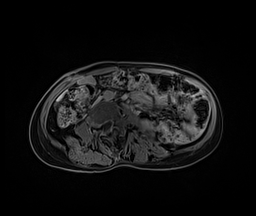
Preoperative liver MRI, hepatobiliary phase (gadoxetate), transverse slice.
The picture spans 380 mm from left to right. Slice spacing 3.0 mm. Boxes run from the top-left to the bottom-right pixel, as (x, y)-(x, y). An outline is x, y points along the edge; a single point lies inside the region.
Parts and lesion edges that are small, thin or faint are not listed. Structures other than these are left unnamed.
The right paraspinal muscle group (erector spinae) is seen at outline (102, 144) (107, 146) (112, 154) (112, 156) (108, 154) (106, 156) (111, 160) (109, 164) (84, 164) (78, 161) (73, 162) (69, 157) (69, 151) (72, 148) (83, 146) (93, 152) (96, 151) (101, 153) (100, 145). The left paraspinal muscle group (erector spinae) lies at outline (133, 130) (140, 138) (149, 141) (152, 145) (157, 144) (171, 154) (156, 161) (152, 161) (153, 157) (148, 155) (147, 161) (144, 163) (134, 163) (135, 155) (132, 150) (129, 156) (125, 156) (128, 133) (133, 133).